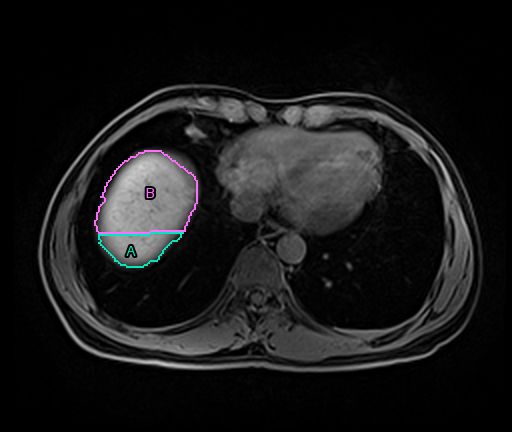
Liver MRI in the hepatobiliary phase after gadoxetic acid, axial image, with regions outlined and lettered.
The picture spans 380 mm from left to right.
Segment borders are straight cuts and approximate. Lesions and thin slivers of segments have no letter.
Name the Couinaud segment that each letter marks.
A: segment 7
B: segment 8